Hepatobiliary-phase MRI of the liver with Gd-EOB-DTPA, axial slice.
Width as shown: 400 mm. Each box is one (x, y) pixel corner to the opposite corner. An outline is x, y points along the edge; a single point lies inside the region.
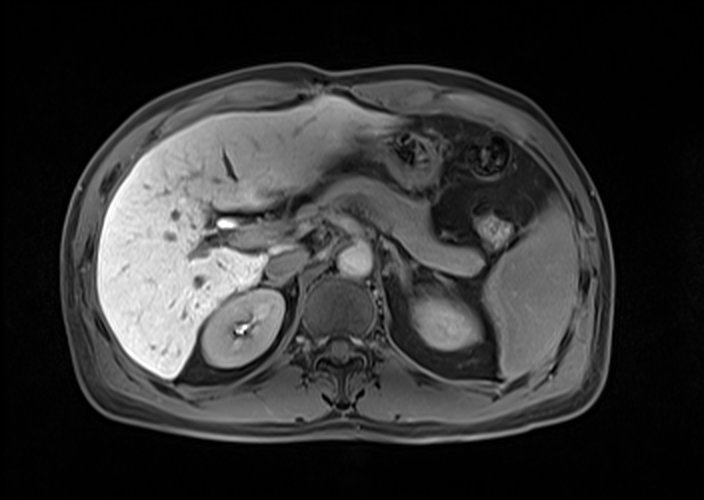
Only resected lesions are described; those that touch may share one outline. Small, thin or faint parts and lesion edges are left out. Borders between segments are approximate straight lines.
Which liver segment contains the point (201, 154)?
Segment IV.
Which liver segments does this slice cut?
Segments III, IV, V and VI.
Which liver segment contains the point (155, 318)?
Segment VI.